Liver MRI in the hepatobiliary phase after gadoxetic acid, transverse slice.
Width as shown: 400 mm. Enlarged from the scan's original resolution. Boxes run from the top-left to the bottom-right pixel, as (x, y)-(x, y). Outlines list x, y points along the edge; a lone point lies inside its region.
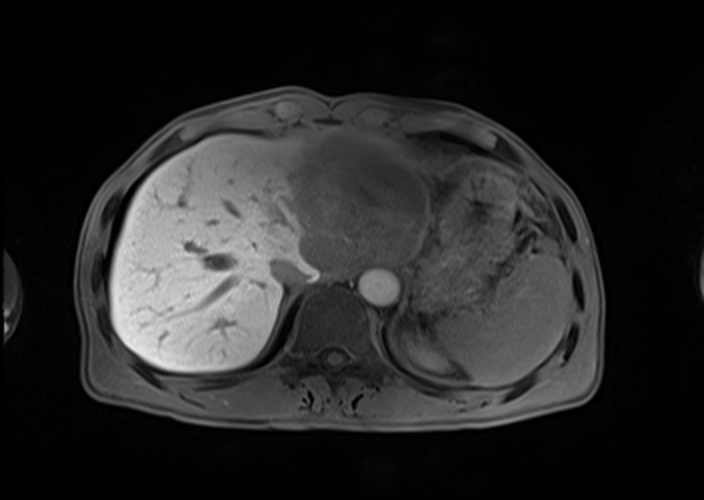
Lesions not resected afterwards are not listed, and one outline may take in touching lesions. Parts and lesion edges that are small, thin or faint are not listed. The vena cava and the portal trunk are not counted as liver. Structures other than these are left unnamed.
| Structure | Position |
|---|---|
| liver | outline (310, 130) (343, 132) (381, 142) (423, 180) (431, 200) (431, 221) (413, 257) (366, 265) (347, 275) (318, 269) (315, 281) (306, 281) (295, 263) (278, 257) (273, 275) (281, 284) (281, 299) (273, 325) (259, 353) (235, 369) (168, 371) (128, 349) (110, 321) (112, 260) (132, 198) (150, 172) (166, 158) (214, 136) (281, 140) |
| spleen | outline (540, 250) (549, 250) (563, 266) (561, 319) (553, 339) (531, 363) (503, 379) (484, 379) (468, 371) (442, 347) (434, 335) (434, 324) (487, 312) (492, 300) (520, 273) (522, 264) |
| lesion | outline (332, 132) (381, 142) (423, 180) (427, 190) (425, 231) (409, 257) (366, 265) (347, 275) (332, 275) (304, 261) (300, 253) (302, 212) (294, 203) (286, 176) (304, 159) (308, 148); measuring 85 mm on this slice; darker than the surrounding parenchyma |